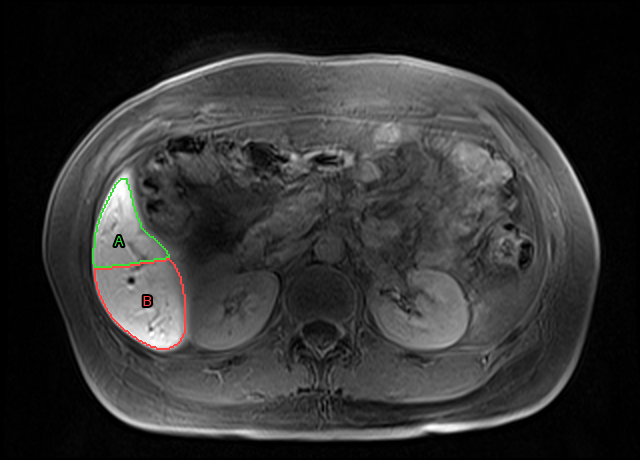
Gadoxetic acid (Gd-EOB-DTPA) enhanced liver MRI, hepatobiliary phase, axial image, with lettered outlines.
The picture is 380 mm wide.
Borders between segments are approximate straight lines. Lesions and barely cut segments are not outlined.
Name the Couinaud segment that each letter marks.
A: Couinaud segment V
B: Couinaud segment VI